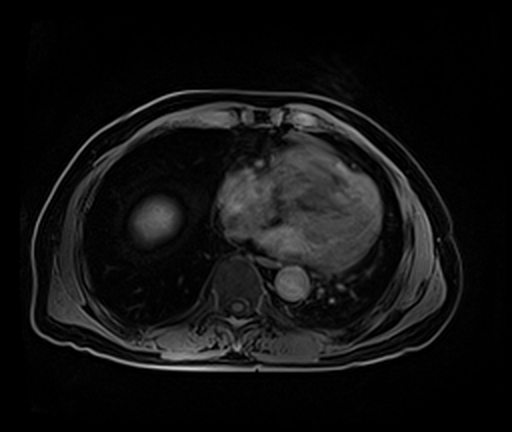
Gd-EOB-DTPA MRI, hepatobiliary phase, before liver resection, axial slice.
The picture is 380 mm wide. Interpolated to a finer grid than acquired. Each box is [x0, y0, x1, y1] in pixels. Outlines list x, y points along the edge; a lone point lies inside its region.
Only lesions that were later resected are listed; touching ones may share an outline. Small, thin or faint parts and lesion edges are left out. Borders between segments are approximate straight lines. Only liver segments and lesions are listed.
Segment 8 lies at outline 150,204 163,204 173,214 171,227 155,237 146,237 138,229 138,216.